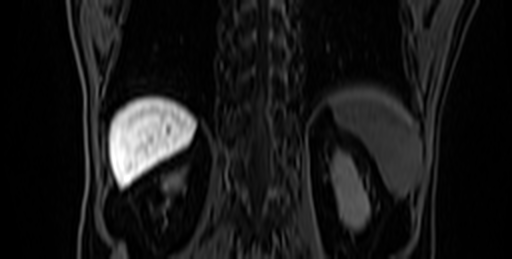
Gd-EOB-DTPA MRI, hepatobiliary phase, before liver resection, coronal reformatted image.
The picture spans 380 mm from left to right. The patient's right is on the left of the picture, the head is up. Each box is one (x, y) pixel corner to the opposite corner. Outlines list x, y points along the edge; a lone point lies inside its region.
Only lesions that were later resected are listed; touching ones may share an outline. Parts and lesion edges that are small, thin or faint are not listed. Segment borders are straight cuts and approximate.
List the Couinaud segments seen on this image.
Segments VI and VII.
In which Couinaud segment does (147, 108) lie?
Segment VII.
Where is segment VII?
Outline 141,97 162,97 165,101 174,101 193,120 114,120 121,109 125,109 131,101 138,101.
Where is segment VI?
Outline 113,121 194,121 195,128 191,140 182,149 170,153 162,161 157,161 145,169 128,185 119,185 110,160 110,130.
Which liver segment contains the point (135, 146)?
Segment VI.